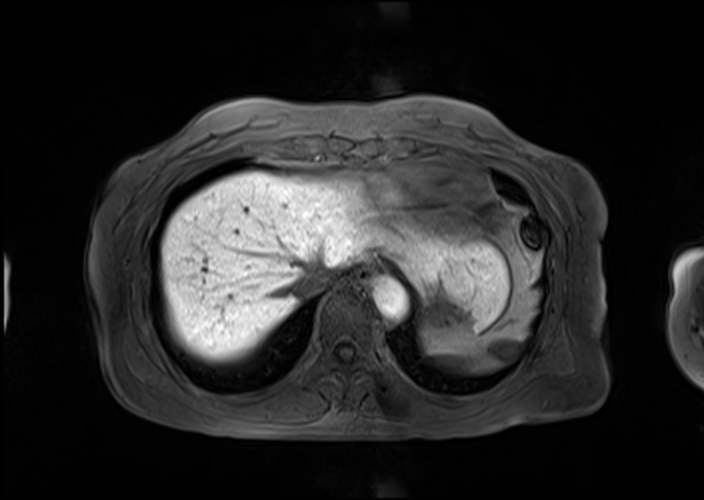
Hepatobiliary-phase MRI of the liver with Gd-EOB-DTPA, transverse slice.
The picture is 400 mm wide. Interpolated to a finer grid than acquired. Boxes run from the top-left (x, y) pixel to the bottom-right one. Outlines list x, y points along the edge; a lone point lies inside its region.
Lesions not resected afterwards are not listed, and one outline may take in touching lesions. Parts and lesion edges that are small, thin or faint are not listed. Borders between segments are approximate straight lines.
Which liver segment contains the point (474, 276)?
Segment II.
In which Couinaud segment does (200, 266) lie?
Segment VIII.
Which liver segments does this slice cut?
Segments II, IV, VII and VIII.